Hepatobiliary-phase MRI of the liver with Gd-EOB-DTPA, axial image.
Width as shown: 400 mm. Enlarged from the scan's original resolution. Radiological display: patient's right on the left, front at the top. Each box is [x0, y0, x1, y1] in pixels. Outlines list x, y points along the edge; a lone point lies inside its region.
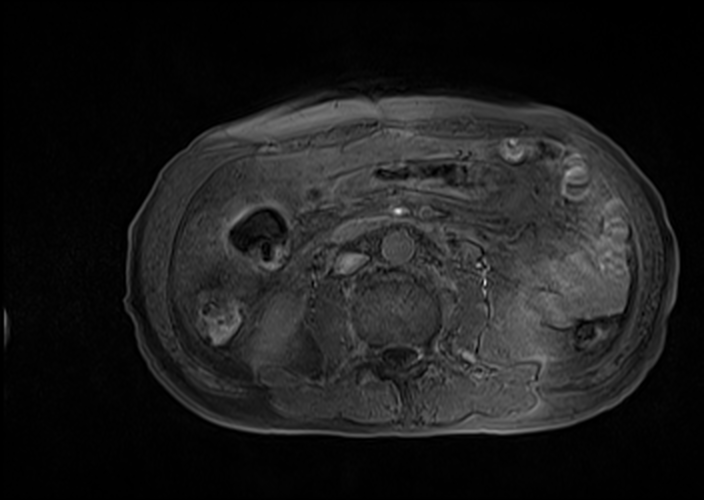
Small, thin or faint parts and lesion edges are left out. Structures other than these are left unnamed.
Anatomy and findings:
- Right paraspinal muscle group: (365, 402)
- Left paraspinal muscle group: (445, 401)